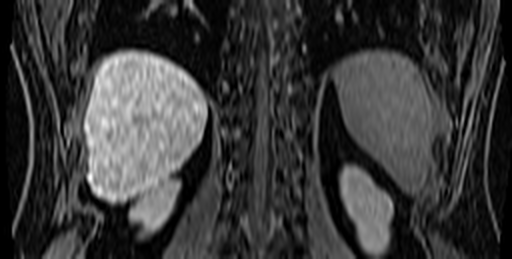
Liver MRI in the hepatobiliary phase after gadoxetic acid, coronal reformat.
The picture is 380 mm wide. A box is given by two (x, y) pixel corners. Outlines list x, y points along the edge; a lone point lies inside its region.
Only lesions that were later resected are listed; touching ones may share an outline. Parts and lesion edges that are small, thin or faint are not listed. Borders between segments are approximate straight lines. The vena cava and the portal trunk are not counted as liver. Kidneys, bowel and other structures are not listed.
The liver lies at outline (114, 53) (151, 53) (153, 57) (171, 61) (195, 82) (207, 110) (203, 132) (179, 168) (123, 201) (100, 197) (88, 180) (90, 150) (86, 114) (98, 69) (102, 61). The spleen is seen at outline (368, 53) (401, 57) (411, 65) (425, 90) (431, 128) (423, 172) (415, 189) (401, 185) (356, 140) (344, 120) (334, 74) (344, 61) (366, 57).